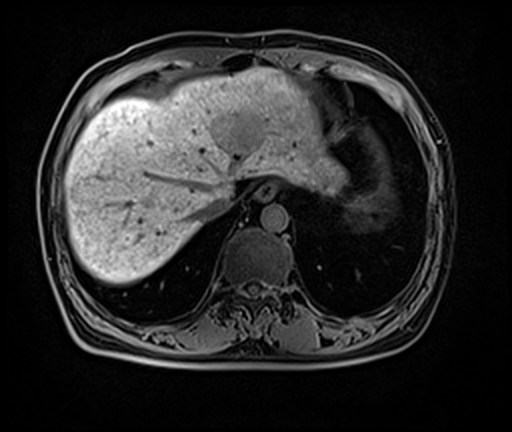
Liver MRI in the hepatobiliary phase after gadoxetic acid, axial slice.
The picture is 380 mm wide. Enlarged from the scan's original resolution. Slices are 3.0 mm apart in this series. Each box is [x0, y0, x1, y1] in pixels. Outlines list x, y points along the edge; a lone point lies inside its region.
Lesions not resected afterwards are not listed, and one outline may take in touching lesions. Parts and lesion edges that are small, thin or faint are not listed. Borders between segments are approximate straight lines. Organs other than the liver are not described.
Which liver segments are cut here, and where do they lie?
Segment 1 occupies outline 228,182 231,182 233,184 233,193 229,197 218,197 216,195 218,188 220,186 223,186 224,184 227,184. Segment 2 occupies outline 250,68 273,68 307,94 319,122 319,133 325,153 343,170 343,181 337,189 326,191 305,183 294,183 279,173 262,173 228,181 214,143 204,80 214,76 233,76. Segment 4 lies at outline 192,80 205,82 213,143 227,176 227,183 220,185 215,193 205,187 148,169 115,151 80,139 86,126 108,104 122,98 161,100 184,82. Segment 7 is seen at outline 184,218 197,220 199,227 159,267 131,281 116,283 94,275 82,263 76,251 76,246 149,230. Segment 8 is seen at outline 78,140 115,152 158,174 205,188 213,192 215,197 191,217 74,247 68,223 66,172. Focal liver lesion: [212, 106, 263, 155], in segment 2, longest diameter 41 mm here, hypointense to the surrounding liver.